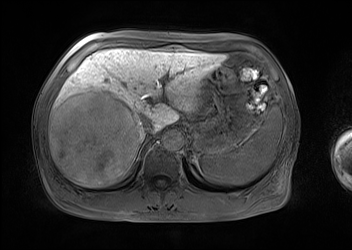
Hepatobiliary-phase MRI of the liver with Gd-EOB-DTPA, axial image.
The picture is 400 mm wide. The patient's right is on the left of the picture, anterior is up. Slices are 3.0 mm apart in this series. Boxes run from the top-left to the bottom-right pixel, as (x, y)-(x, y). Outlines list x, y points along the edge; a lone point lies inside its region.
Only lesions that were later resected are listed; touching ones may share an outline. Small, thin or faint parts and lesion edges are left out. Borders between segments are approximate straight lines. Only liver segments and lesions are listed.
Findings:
- Segment 1: (161, 114)
- Segment 3: (187, 71)
- Segment 4: (142, 71)
- Segment 7: (92, 140)
- Segment 8: (103, 76)
- Liver lesion: (51, 94)-(138, 183); located in segment 7; longest diameter 105 mm here; hypointense to the surrounding liver